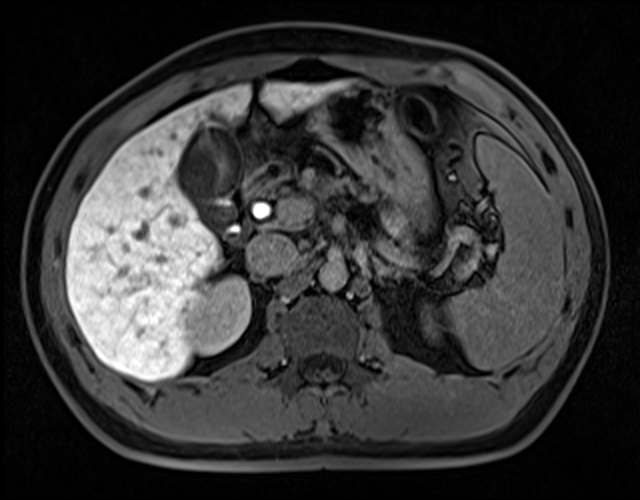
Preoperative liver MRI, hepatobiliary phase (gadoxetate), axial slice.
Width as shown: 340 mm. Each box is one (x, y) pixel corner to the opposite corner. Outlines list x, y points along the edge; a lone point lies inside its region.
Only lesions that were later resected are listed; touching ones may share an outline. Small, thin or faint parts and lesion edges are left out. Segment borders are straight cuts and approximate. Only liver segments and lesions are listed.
S3: (262, 82) to (345, 115). S4: outline 240,84 249,86 251,90 251,97 245,111 237,117 226,117 215,111 208,113 193,126 187,141 168,117 192,102 197,102 214,92 221,92. S5: (70, 116) to (215, 247). S6: (66, 236) to (217, 379).
This slice passes through no resected lesion.